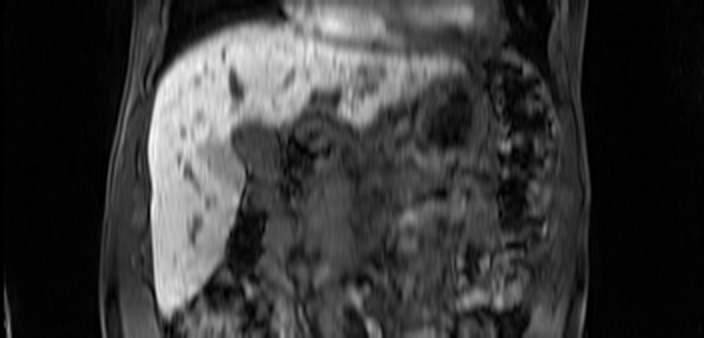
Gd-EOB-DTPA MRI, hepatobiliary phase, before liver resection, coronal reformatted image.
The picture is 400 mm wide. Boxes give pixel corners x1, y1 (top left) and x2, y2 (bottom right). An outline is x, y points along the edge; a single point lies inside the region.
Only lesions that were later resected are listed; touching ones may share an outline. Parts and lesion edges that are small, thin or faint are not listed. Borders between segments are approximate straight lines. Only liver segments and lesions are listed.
S2 lies at outline 343,42 352,42 357,53 406,58 409,63 418,63 421,69 440,69 441,72 438,78 397,80 399,85 417,85 416,89 342,89 340,83 330,83 330,80 336,48. S3 is seen at outline 342,90 411,90 411,93 397,94 388,105 379,105 371,120 342,120 336,109. S4: outline 303,37 332,37 341,43 333,54 329,83 313,85 309,104 303,107 300,115 275,115 273,120 242,120 249,111 264,106 267,100 278,100 284,93 300,67. S5 is seen at outline 150,127 231,127 231,146 245,175 221,262 215,265 213,273 187,304 177,305 170,316 160,315 154,283 150,215 152,180 148,157. S8 occupies outline 243,16 276,16 288,26 302,26 305,32 313,33 301,38 299,67 279,98 267,99 264,105 249,110 236,126 150,126 158,80 180,48 188,48 213,26 240,21.
No resected lesion lies on this slice.